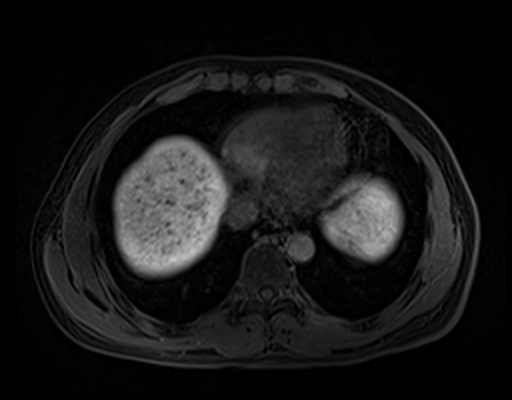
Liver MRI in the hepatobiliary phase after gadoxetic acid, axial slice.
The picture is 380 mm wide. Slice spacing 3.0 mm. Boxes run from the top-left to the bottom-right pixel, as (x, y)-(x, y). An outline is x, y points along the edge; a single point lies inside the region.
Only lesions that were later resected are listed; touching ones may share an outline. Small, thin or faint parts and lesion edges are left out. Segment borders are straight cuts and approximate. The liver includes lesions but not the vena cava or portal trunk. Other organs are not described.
Liver: (114, 136)-(225, 273) and (326, 182)-(399, 257).